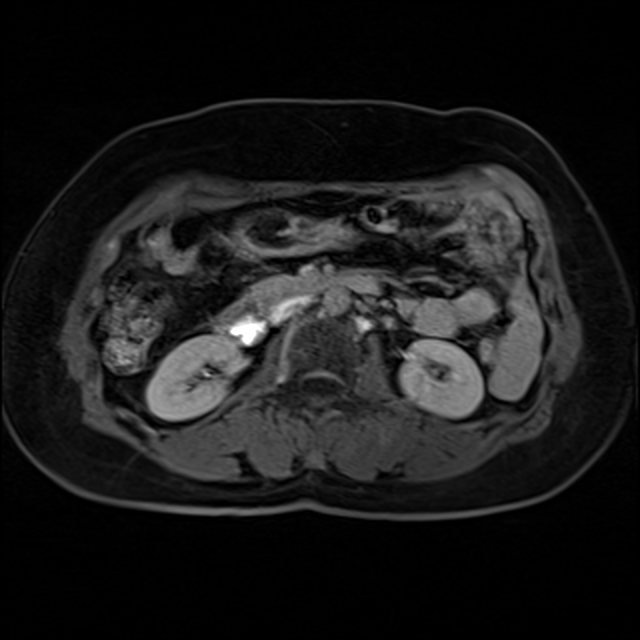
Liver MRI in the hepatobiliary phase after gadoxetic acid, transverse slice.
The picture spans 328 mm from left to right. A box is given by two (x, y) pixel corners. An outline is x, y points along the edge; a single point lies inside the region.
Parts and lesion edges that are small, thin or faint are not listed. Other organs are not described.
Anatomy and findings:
- Right paraspinal muscle group: (156, 408)-(307, 475)
- Left paraspinal muscle group: (318, 416)-(479, 481)